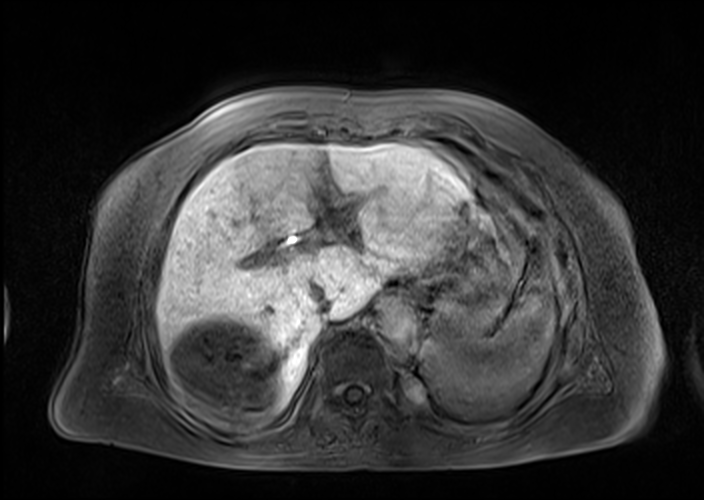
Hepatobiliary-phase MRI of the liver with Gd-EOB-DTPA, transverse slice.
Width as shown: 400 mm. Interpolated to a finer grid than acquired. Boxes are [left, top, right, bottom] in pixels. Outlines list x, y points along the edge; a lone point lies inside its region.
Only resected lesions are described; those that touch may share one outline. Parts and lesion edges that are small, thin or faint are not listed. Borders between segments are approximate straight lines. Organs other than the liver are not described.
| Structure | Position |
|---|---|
| S1 | (349, 279) |
| S3 | (408, 201) |
| S4 | (282, 185) |
| S7 | (238, 370) |
| S8 | (219, 259) |
| hepatic lesion | [168, 318, 281, 427]; in S7; 69 mm across on this slice; hypointense relative to the liver |